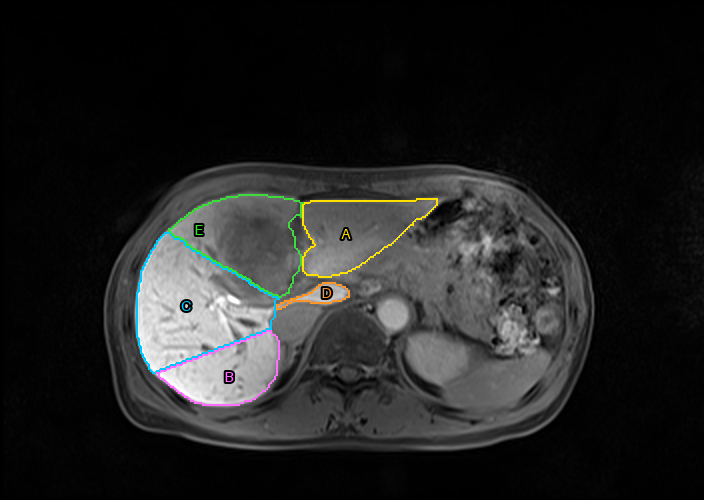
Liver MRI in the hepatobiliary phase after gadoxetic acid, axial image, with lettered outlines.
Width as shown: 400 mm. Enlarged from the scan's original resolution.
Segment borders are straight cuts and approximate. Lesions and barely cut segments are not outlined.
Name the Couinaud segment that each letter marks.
A: segment III
B: segment VII
C: segment VIII
D: segment I
E: segment IV